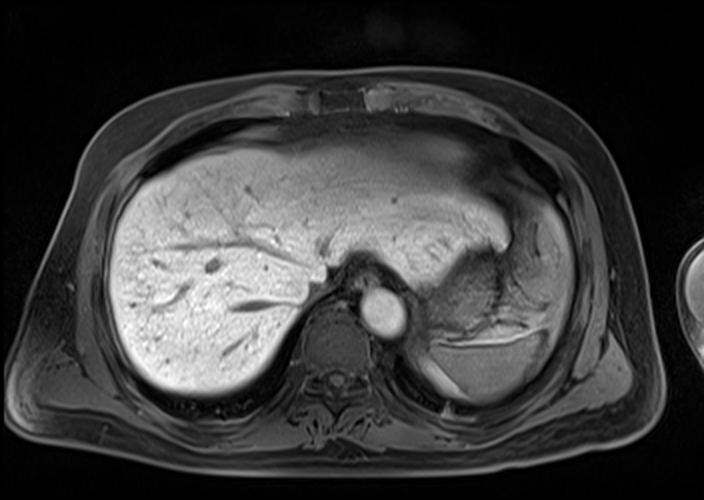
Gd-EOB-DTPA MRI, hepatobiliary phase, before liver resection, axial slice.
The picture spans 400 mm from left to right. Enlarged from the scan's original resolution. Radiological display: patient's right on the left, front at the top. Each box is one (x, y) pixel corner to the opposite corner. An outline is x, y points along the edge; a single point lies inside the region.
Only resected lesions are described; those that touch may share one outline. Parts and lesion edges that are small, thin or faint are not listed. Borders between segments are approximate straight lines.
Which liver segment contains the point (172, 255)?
Couinaud segment VIII.
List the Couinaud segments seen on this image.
Couinaud segments II, IV, VII and VIII.